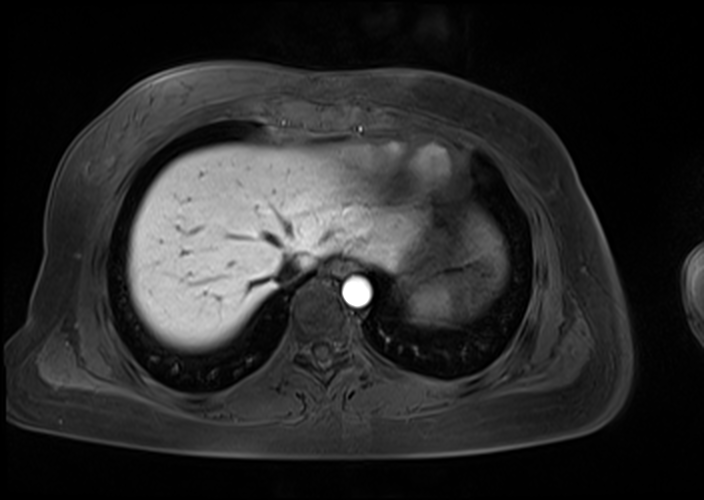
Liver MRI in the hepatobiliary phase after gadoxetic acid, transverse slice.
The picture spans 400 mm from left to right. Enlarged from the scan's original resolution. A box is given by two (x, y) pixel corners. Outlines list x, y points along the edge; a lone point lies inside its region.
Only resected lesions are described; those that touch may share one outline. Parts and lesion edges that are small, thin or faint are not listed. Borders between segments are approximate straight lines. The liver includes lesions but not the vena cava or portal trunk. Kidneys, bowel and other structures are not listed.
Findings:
- Liver: (130, 146)-(421, 345)
- Spleen: (448, 278)-(485, 313)
No resected lesion lies on this slice.